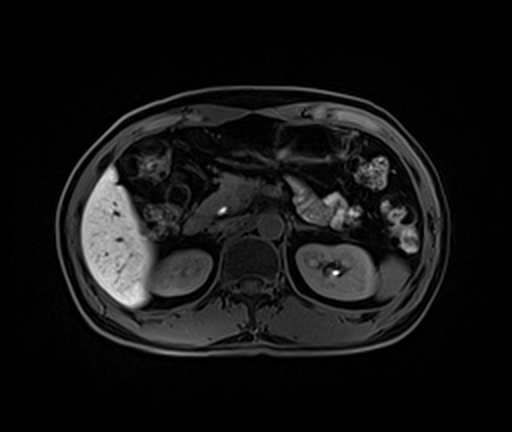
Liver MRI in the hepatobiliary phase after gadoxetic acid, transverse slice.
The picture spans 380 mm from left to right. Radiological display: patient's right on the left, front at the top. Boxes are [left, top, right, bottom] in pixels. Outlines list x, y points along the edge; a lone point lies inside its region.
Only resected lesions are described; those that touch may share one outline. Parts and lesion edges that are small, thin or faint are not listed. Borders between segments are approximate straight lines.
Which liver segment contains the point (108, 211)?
S5.
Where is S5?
[80, 166, 143, 235].
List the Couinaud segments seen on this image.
S5 and S6.
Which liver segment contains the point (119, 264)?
S6.
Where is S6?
[82, 234, 151, 307].